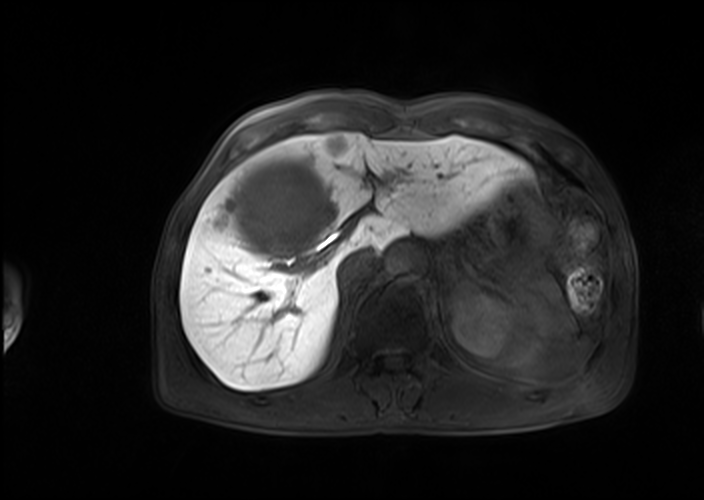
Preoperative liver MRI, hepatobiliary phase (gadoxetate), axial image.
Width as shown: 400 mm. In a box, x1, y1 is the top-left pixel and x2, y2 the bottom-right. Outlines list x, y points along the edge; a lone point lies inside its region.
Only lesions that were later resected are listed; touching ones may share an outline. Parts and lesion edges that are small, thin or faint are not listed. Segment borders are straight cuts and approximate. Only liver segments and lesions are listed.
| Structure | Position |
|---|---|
| S1 | x1=342 y1=214 x2=401 y2=255 |
| S3 | x1=386 y1=136 x2=531 y2=235 |
| S4 | outline 332,134 359,134 368,142 403,142 385,215 374,205 374,196 380,186 389,186 392,178 378,175 367,165 361,179 371,184 371,197 336,227 256,157 262,150 290,138 |
| S5 | outline 252,156 337,228 323,252 323,265 338,252 343,255 331,275 182,321 180,282 194,224 206,202 230,172 |
| S6 | outline 332,274 335,274 337,303 325,347 319,363 299,381 263,389 232,387 208,367 186,335 182,323 186,320 |
| hepatic lesion | x1=226 y1=158 x2=341 y2=257 and x1=324 y1=134 x2=347 y2=157; located in S5, extending into S4; 66 mm across on this slice (largest piece); hypointense to the surrounding liver |